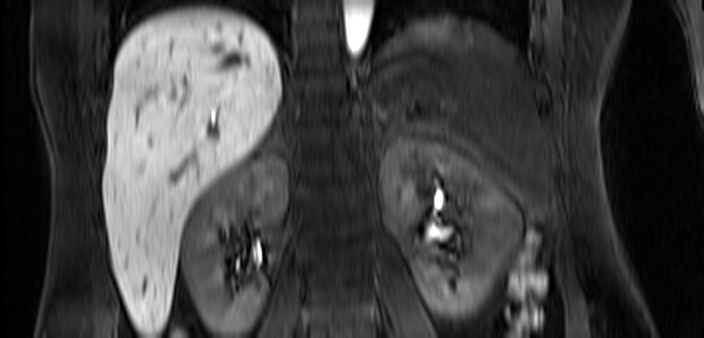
Gd-EOB-DTPA MRI, hepatobiliary phase, before liver resection, coronal reformat.
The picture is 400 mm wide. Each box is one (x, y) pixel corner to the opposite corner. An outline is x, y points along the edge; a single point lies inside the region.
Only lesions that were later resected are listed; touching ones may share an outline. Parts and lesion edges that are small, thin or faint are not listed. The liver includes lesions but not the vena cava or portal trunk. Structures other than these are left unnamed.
The liver lies at outline 189,5 214,5 217,11 235,11 252,26 258,26 277,59 281,93 265,130 253,146 210,179 191,202 179,233 169,310 159,337 144,337 132,320 112,262 102,194 102,175 108,162 108,112 114,93 118,48 124,46 126,38 143,21 162,16 164,11 186,11. Spleen: outline 449,26 478,26 509,54 533,107 546,179 523,179 490,157 480,133 466,130 470,122 444,89 434,99 416,98 420,80 402,64 442,63 446,69 432,38.
This slice passes through no resected lesion.